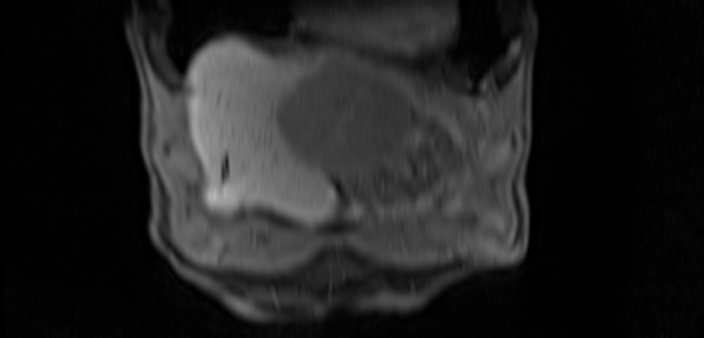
Preoperative liver MRI, hepatobiliary phase (gadoxetate), coronal reconstruction from the axial series.
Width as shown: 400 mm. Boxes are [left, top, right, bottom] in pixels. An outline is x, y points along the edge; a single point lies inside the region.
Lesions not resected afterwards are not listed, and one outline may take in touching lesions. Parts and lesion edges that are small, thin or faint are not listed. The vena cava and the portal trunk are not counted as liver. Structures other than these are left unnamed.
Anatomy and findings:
- Liver: [188, 37, 423, 226]
- Liver lesion: [274, 53, 419, 173]; 82 mm across on this slice; darker than the surrounding parenchyma